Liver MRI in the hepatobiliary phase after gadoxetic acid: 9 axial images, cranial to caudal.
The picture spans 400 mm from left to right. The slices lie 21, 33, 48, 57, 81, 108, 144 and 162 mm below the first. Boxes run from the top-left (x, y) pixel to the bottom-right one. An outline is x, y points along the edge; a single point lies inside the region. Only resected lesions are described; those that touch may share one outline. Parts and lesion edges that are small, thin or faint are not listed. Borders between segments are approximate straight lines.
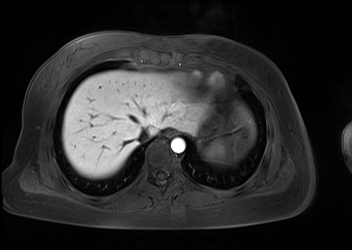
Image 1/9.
Shows segments II, IV, VII and VIII.
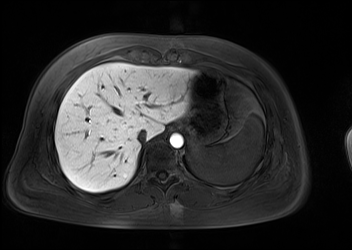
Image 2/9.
Shows segments I, II, IV, VII and VIII.
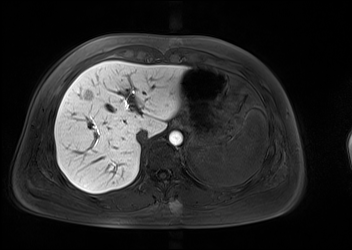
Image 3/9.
Shows segments I, II, IV, VII and VIII. Lesion at (83, 89) to (93, 101), lying in segment VIII, longest diameter 15 mm here, hypointense to the surrounding liver.
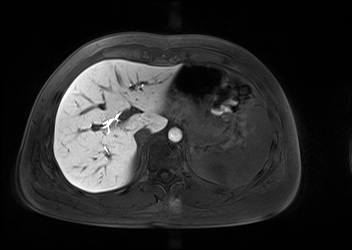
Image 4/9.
Shows segments I, III, IV, VII and VIII.
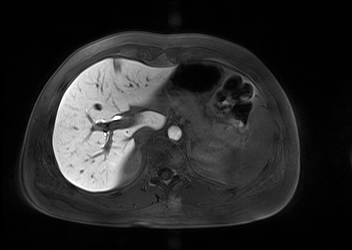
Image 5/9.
Shows segments I, III, IV, V and VI.
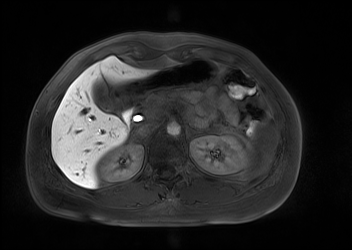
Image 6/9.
Shows segments III, IV, V and VI.
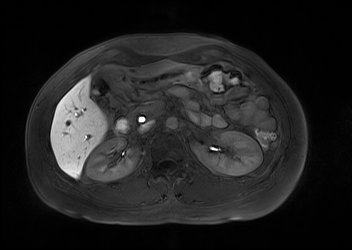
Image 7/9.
Shows segments V and VI.
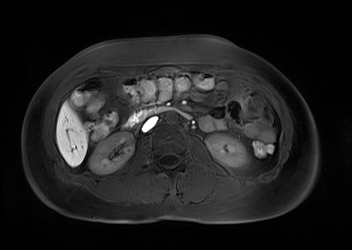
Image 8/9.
Shows the liver.
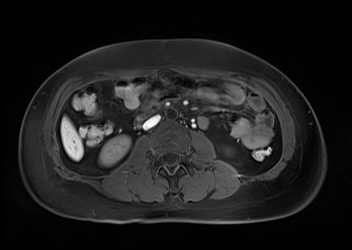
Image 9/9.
Shows the liver.
Impression: lesion in segment VIII, up to 15 mm across; later resected. Pathology result on record: regenerative nodules.